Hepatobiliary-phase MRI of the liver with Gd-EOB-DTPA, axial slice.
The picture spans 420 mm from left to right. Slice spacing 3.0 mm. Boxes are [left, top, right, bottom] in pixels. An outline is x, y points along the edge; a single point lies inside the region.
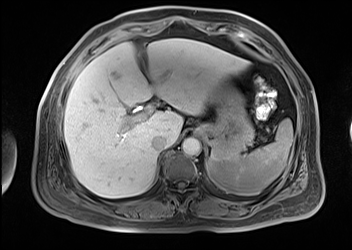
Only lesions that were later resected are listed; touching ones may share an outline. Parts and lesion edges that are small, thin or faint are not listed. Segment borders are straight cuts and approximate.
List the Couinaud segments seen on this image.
Segments I, III, IV, V and VI.
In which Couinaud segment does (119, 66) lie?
Segment IV.
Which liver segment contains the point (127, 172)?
Segment VI.
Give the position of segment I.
Outline 167,109 170,109 171,111 182,117 182,124 178,136 170,145 168,145 166,139 162,135 154,135 152,130 146,123 146,120 155,111 164,111.
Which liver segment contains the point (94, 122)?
Segment V.